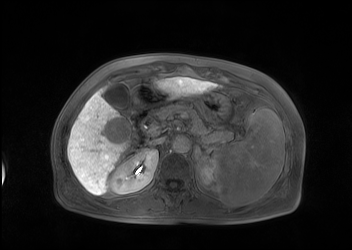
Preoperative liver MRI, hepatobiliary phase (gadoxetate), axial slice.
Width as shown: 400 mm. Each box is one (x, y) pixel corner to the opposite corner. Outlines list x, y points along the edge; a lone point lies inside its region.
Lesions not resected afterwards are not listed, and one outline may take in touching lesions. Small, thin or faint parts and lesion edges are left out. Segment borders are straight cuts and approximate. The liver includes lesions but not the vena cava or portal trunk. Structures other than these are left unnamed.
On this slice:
- Liver: (68, 92) to (131, 194) and (156, 77) to (216, 96)
- Spleen: (213, 108) to (285, 204)
- Right back muscle group (paraspinal): (141, 204)
- Left back muscle group (paraspinal): (202, 207)
- Lesion: (101, 117) to (131, 143); located in S5; measuring 36 mm on this slice; hypointense relative to the liver